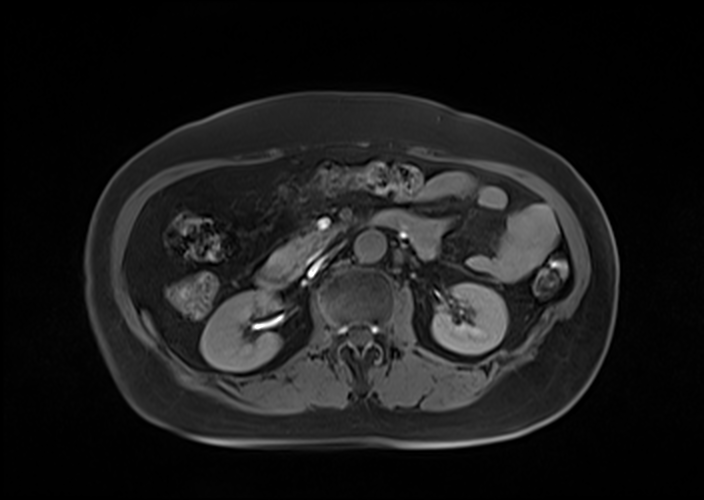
Liver MRI in the hepatobiliary phase after gadoxetic acid, transverse slice.
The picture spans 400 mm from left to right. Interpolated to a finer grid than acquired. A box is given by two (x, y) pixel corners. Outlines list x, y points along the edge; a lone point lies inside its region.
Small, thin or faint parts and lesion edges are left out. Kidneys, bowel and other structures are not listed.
{"right paraspinal musculature": "(238, 360)-(349, 411)", "left paraspinal musculature": "(370, 356)-(483, 411)"}